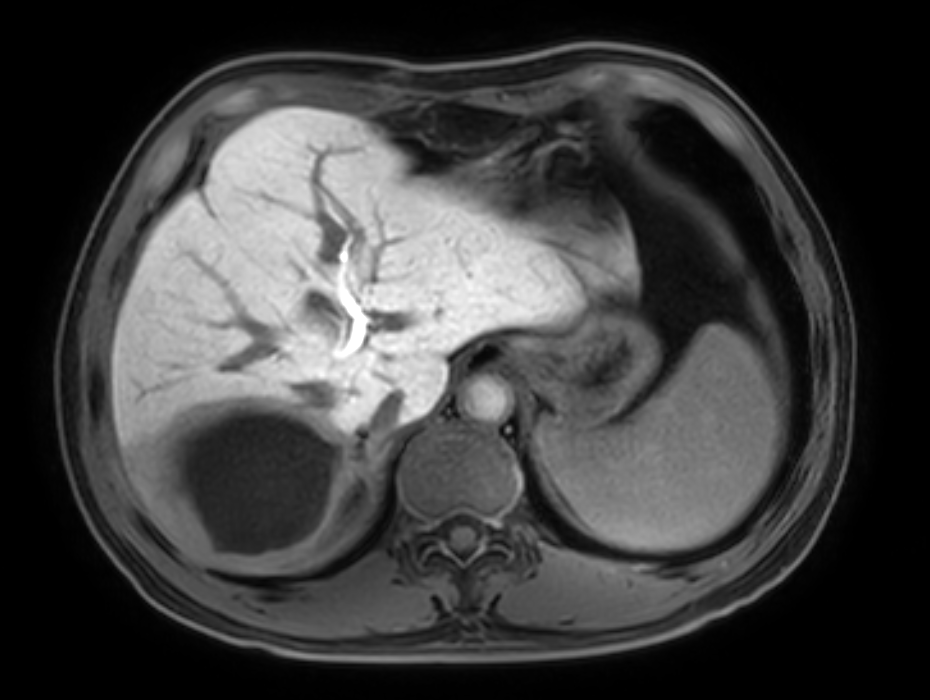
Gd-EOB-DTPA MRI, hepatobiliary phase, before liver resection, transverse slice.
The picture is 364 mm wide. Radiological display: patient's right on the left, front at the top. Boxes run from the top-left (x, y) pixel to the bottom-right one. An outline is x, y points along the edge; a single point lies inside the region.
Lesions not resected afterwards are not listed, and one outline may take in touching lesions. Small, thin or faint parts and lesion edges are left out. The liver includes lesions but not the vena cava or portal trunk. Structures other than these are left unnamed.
{"liver": "outline 272,110 343,112 384,134 412,172 451,200 562,254 580,279 583,309 560,330 499,332 444,350 446,387 424,418 398,427 405,384 381,397 350,477 304,556 278,571 233,571 199,563 128,475 112,408 112,341 132,272 167,214 204,191 233,134", "spleen": "outline 711,324 734,332 751,350 777,395 781,427 771,469 745,509 712,534 671,545 622,543 597,531 561,493 542,462 535,430 547,423 558,432 611,432 634,424 670,388", "lesion": "outline 233,410 301,417 320,437 343,449 321,528 291,549 210,551 204,523 181,493 179,440 215,414; measuring 66 mm on this slice; hypointense relative to the liver"}